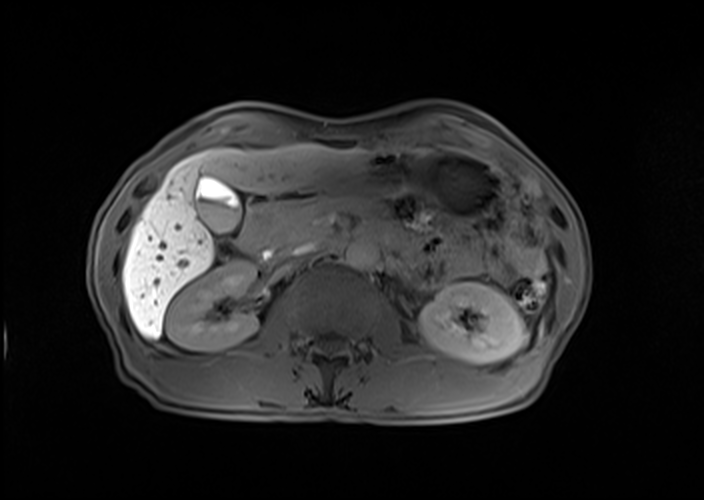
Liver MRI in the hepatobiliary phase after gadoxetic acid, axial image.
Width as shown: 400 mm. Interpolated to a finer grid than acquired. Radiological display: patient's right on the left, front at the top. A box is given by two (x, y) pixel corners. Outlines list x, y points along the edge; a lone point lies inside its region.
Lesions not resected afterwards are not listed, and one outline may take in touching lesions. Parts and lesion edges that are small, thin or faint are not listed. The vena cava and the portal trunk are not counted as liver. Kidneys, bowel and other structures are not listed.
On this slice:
- Liver: outline (302, 142) (334, 150) (367, 150) (371, 161) (357, 171) (306, 183) (281, 193) (242, 191) (221, 177) (198, 171) (193, 184) (193, 211) (195, 219) (213, 238) (213, 263) (171, 296) (163, 312) (159, 339) (146, 339) (130, 315) (122, 270) (132, 228) (164, 183) (168, 168) (181, 162) (182, 158) (191, 158) (196, 152) (212, 148) (249, 152)
- Right paraspinal musculature: (166, 354)-(319, 407)
- Left paraspinal musculature: (336, 360)-(503, 409)
This slice passes through no resected lesion.